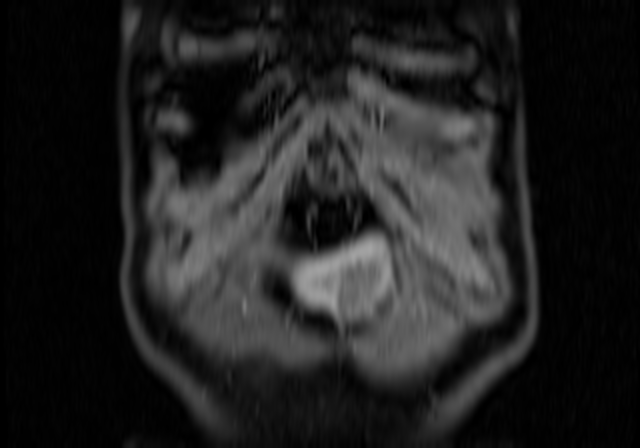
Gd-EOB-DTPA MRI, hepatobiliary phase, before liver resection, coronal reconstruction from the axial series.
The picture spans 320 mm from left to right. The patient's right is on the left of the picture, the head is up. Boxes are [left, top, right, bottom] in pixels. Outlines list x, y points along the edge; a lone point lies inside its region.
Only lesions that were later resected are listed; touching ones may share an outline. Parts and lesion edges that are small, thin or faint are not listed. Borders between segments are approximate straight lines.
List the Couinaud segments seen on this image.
Segment III.
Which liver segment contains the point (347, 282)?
Segment III.